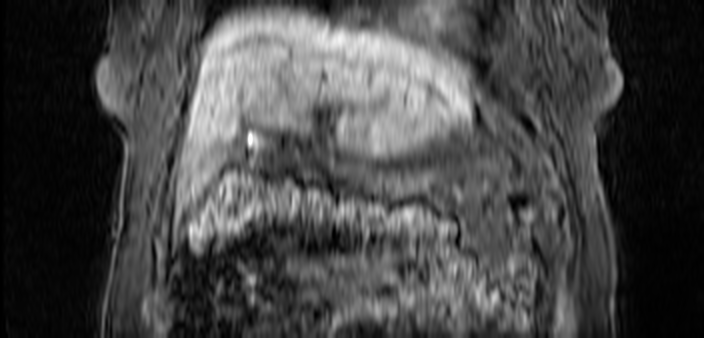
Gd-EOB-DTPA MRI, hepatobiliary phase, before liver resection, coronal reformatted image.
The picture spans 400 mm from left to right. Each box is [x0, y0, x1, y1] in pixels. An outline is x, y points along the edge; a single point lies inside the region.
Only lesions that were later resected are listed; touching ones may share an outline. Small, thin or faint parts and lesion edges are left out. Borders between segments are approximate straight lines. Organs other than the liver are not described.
Couinaud segment II lies at (377, 64). Couinaud segment III: (379, 125). Couinaud segment IV lies at (287, 67). Couinaud segment V lies at (209, 142). Couinaud segment VIII lies at (215, 79).
No lesion that was later resected is cut by this slice.